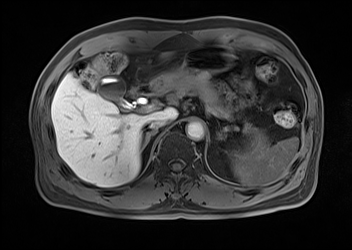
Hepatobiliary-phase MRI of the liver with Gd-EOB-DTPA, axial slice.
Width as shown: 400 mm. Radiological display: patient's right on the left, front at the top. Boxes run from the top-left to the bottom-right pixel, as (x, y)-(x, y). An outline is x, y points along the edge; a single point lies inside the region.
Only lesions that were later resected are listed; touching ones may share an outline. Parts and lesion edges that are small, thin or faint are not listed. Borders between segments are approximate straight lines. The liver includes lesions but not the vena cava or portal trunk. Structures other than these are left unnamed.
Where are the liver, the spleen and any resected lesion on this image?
Liver: outline (68, 72) (72, 72) (73, 76) (79, 79) (87, 91) (98, 94) (112, 102) (121, 114) (145, 116) (162, 111) (166, 107) (172, 107) (178, 111) (178, 116) (174, 120) (147, 120) (143, 124) (140, 129) (142, 131) (140, 167) (137, 175) (130, 181) (115, 187) (97, 186) (79, 177) (60, 156) (51, 117) (51, 104) (59, 84). Spleen: outline (291, 138) (297, 139) (298, 148) (276, 177) (268, 179) (267, 181) (248, 181) (247, 179) (241, 177) (237, 173) (235, 169) (236, 159) (244, 158) (252, 153) (258, 154) (265, 151) (271, 151) (274, 147).
No resected lesion lies on this slice.